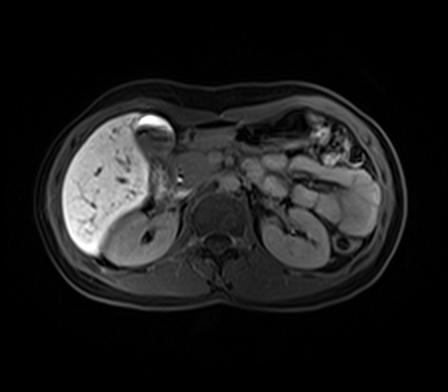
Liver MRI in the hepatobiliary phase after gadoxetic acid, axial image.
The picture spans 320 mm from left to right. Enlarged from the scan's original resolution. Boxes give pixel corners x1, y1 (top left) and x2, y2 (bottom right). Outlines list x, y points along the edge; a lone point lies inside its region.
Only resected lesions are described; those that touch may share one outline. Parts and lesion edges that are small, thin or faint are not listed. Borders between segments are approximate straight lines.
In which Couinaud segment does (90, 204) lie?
S6.
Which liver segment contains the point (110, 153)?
S5.
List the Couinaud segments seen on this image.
S5 and S6.